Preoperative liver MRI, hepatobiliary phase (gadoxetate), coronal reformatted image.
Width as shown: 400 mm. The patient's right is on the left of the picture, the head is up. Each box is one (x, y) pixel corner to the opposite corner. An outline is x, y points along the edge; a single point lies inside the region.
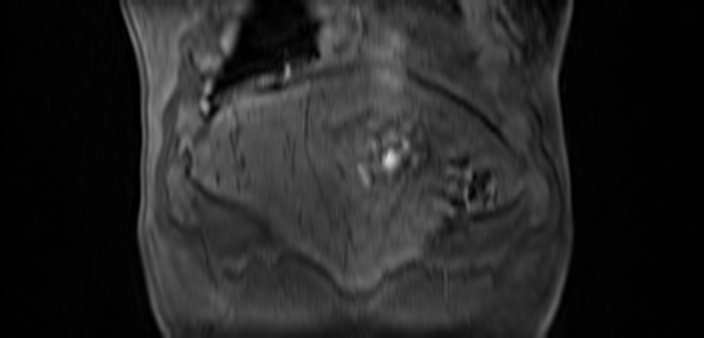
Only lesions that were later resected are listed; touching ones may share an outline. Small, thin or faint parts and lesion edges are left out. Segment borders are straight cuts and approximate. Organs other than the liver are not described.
{"Couinaud segment III": "(388, 157)"}
No lesion that was later resected is cut by this slice.